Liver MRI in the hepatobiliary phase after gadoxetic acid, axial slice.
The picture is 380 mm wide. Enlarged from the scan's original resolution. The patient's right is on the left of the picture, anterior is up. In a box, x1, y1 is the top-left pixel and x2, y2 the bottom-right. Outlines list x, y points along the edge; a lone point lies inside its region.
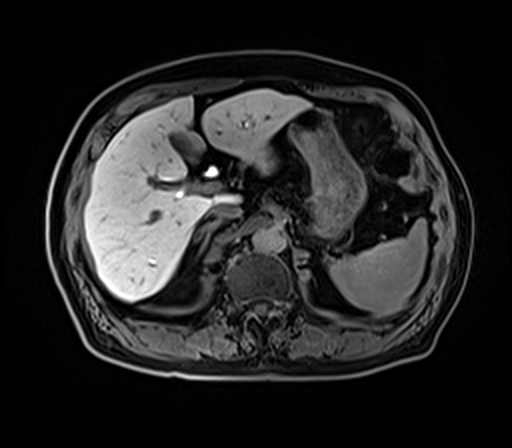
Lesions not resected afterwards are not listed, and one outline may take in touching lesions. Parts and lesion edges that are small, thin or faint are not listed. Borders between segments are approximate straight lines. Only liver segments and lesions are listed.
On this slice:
- Couinaud segment III: outline 262,88 297,96 309,102 309,107 290,117 267,138 265,149 271,165 265,171 259,165 246,161 235,153 212,145 202,125 204,112 210,106 226,98
- Couinaud segment IV: outline 186,96 193,98 193,117 189,124 189,131 193,132 203,145 194,147 187,137 179,133 167,134 171,147 177,152 185,166 184,173 130,122 154,108 159,108 176,98 185,98
- Couinaud segment V: outline 128,122 185,174 179,179 156,179 153,185 160,190 182,196 201,196 211,200 211,205 205,211 86,211 86,204 92,193 92,176 96,164 114,136
- Couinaud segment VI: outline 86,212 203,213 193,224 189,239 167,281 157,291 130,301 116,295 98,275 96,260 86,235
This slice passes through no resected lesion.